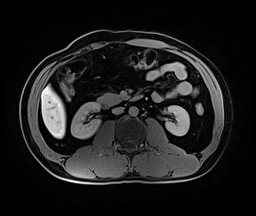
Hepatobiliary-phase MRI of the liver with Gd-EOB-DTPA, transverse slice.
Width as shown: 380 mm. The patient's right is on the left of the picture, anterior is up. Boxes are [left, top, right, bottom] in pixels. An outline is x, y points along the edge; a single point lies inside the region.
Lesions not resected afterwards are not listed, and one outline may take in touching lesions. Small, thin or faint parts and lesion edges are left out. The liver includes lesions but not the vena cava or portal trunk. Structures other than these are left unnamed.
On this slice:
- Liver: outline 47,86 48,86 57,96 64,112 64,132 61,137 54,136 46,126 43,119 41,96 42,92
- Right paraspinal muscle group (erector spinae): outline 103,155 117,155 125,158 127,162 126,170 123,172 120,176 79,176 73,174 65,166 65,162 72,156
- Left paraspinal muscle group (erector spinae): outline 152,153 159,155 164,154 195,157 198,160 198,166 193,172 187,175 173,176 172,173 169,171 166,174 160,176 142,176 135,169 134,160 136,157 142,156 145,154 148,155